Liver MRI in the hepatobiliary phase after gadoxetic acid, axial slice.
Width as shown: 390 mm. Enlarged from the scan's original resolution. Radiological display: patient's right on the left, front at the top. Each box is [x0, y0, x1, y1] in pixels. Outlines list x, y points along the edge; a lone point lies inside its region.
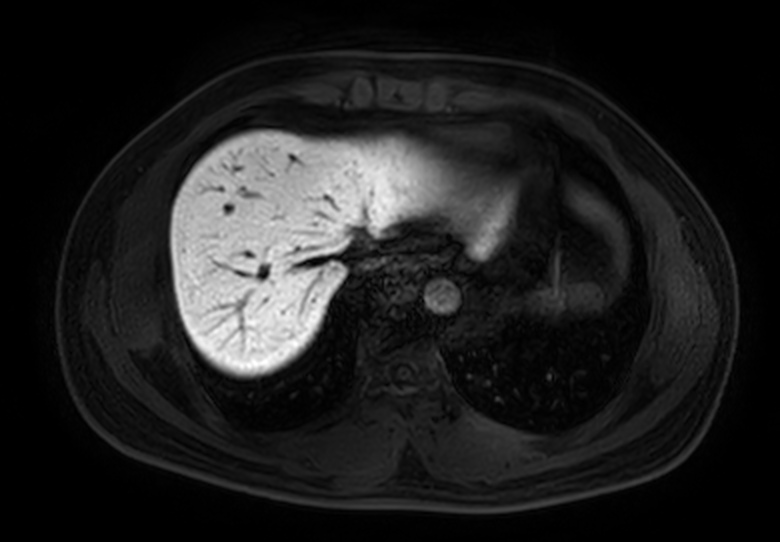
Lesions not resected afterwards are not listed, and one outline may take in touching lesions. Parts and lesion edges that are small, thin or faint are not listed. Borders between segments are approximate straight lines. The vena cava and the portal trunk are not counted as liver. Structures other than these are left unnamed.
Located structures:
- Liver: outline 254,132 277,132 296,140 403,138 427,146 462,170 501,176 513,184 515,215 509,233 476,263 470,259 468,238 455,225 435,217 396,223 377,239 356,229 335,258 345,275 303,343 271,365 251,371 224,369 194,351 176,315 168,228 172,204 192,168 228,140
No lesion that was later resected is cut by this slice.